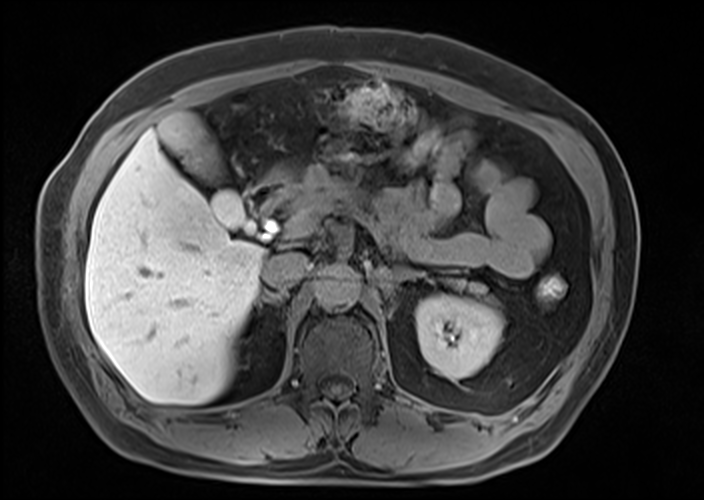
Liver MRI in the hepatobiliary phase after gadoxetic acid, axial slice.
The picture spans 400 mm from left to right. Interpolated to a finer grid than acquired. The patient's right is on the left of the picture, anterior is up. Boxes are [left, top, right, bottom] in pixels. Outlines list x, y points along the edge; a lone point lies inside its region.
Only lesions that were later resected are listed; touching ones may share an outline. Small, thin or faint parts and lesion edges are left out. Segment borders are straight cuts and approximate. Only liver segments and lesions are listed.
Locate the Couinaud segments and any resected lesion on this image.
Segment V occupies [86, 128, 261, 295]. Segment VI: [86, 290, 255, 403].